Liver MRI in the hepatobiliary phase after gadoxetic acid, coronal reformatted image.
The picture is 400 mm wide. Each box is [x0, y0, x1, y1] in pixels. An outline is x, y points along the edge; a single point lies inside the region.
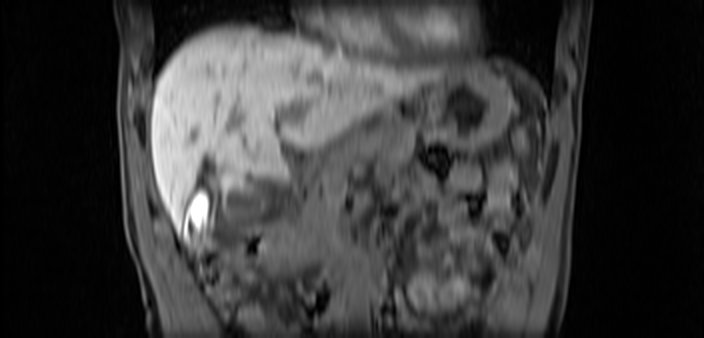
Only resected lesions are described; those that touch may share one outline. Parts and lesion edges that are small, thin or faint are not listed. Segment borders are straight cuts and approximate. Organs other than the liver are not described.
Segment II lies at [308, 53, 429, 110]. Segment III lies at outline 310,111 369,111 369,114 359,115 350,126 337,131 324,147 313,147 310,152 305,152 297,142 289,142 282,136 282,128 302,127 304,117. Segment IV is seen at outline 239,26 319,48 307,104 271,117 281,157 263,157 247,175 275,196 259,220 295,225 251,226 237,249 244,263 214,246 224,230 214,154 240,72. Segment V: [152, 116, 227, 231]. Segment VIII lies at [152, 21, 243, 116].